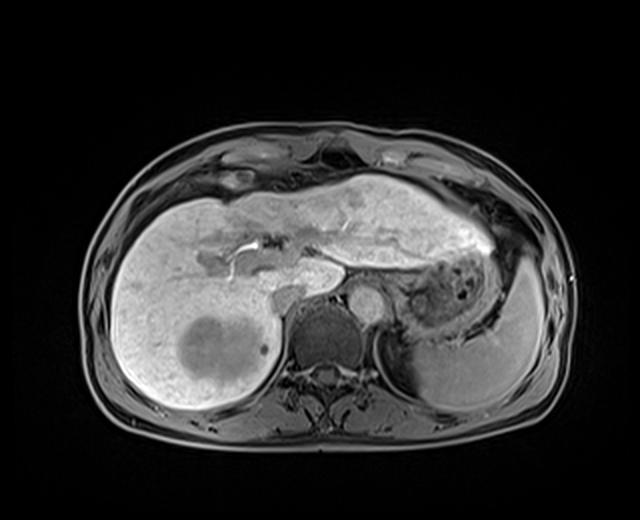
Hepatobiliary-phase MRI of the liver with Gd-EOB-DTPA, axial slice.
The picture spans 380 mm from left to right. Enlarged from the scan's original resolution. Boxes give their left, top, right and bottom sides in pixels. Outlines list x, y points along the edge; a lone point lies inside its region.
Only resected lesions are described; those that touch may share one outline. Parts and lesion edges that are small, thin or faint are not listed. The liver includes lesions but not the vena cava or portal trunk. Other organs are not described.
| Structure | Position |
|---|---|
| liver | outline (366, 174) (387, 176) (425, 192) (479, 226) (495, 249) (489, 255) (466, 249) (421, 267) (342, 265) (345, 279) (339, 285) (309, 297) (301, 285) (272, 289) (269, 297) (281, 320) (281, 347) (261, 385) (241, 399) (188, 411) (162, 405) (128, 381) (110, 345) (112, 286) (124, 254) (156, 216) (196, 198) (233, 202) (252, 192) (295, 194) |
| spleen | outline (524, 260) (529, 260) (535, 270) (539, 286) (537, 347) (529, 365) (501, 395) (475, 407) (450, 407) (432, 401) (422, 391) (418, 368) (414, 367) (414, 348) (453, 352) (487, 336) (502, 317) (502, 306) (516, 285) |
| lesion 1 | outline (208, 316) (241, 316) (259, 326) (267, 355) (255, 377) (236, 381) (231, 387) (218, 387) (208, 385) (203, 379) (194, 383) (180, 371) (176, 359) (178, 338) (198, 318); measuring 55 mm on this slice; hypointense relative to the liver |
| lesion 2 | outline (346, 186) (351, 186) (363, 194) (365, 203) (367, 204) (367, 209) (364, 209) (363, 211) (356, 211) (342, 199) (340, 190); longest diameter 20 mm here |